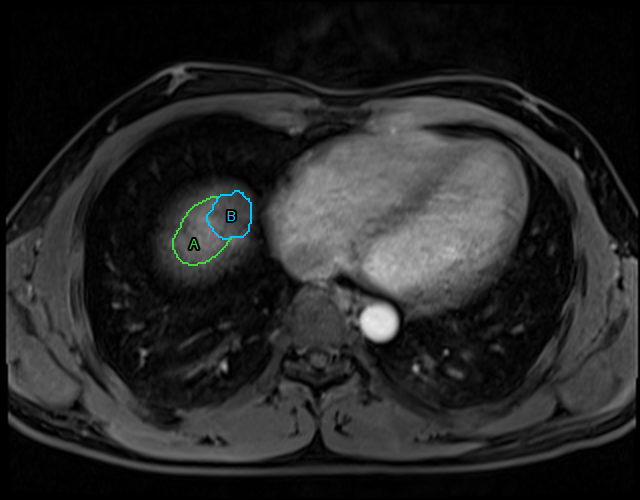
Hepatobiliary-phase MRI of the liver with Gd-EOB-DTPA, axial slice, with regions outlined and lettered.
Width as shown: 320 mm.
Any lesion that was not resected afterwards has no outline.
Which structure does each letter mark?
A: liver
B: focal liver lesion (later resected)